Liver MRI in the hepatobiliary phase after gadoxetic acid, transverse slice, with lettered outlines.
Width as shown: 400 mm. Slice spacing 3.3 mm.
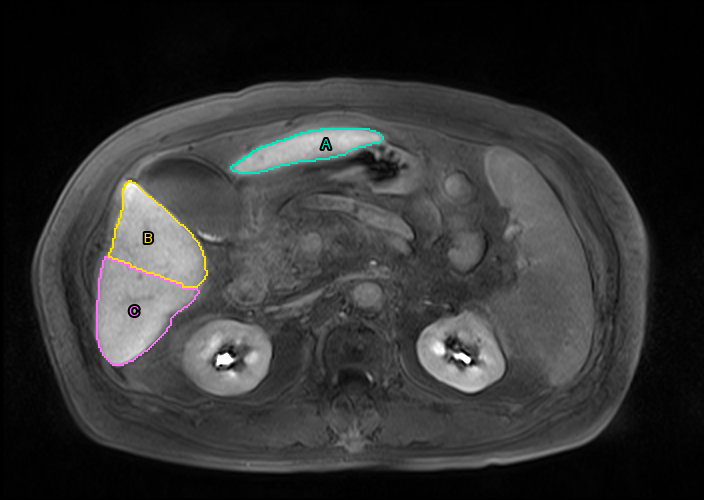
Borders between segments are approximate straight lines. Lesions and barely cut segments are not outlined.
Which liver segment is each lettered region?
A: segment III
B: segment V
C: segment VI